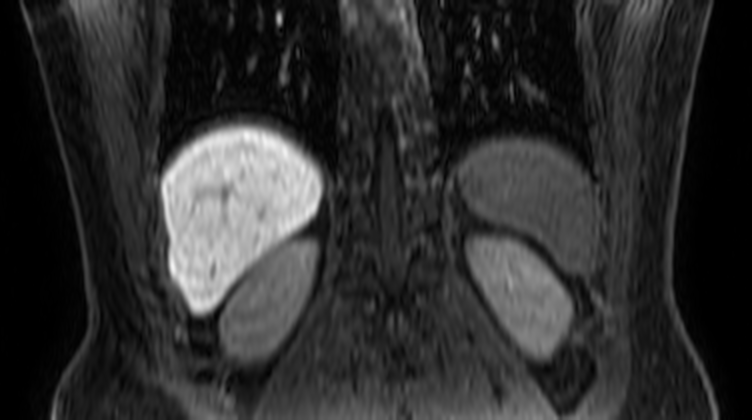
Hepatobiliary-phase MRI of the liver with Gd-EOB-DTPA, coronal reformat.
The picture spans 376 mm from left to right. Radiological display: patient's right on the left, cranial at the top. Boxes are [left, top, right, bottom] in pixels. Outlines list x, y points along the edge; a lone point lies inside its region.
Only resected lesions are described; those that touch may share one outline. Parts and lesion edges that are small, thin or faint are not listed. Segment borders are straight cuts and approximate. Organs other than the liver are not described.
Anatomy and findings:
- Segment 6: [162, 172, 321, 311]
- Segment 7: [170, 128, 313, 171]